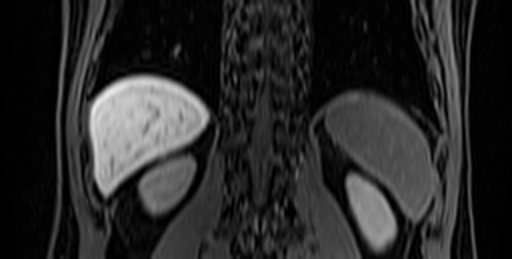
Gd-EOB-DTPA MRI, hepatobiliary phase, before liver resection, coronal reconstruction from the axial series.
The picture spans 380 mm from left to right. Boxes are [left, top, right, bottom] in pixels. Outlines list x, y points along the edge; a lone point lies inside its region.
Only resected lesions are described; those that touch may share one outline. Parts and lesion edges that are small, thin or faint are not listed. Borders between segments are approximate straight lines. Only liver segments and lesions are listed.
Couinaud segment VI lies at (120, 147). Couinaud segment VII lies at (137, 98).
No lesion that was later resected is cut by this slice.